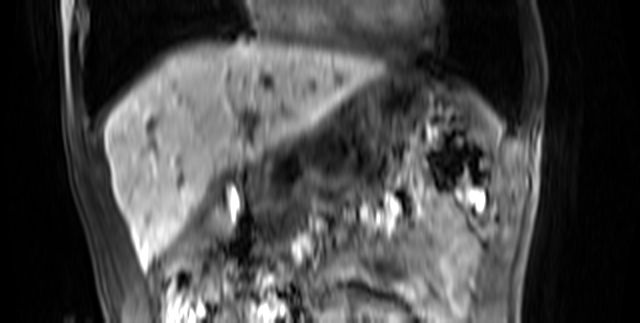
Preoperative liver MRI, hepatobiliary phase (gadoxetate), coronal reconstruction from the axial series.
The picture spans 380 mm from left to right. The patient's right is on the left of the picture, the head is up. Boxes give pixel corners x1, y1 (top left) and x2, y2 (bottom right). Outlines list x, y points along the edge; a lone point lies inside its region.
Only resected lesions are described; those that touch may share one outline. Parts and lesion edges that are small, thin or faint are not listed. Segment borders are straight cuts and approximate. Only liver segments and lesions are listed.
Couinaud segment II: (294, 80). Couinaud segment III is seen at (272, 129). Couinaud segment IV lies at (219, 83). Couinaud segment V: (149, 198). Couinaud segment VIII is seen at (141, 130).
No resected lesion lies on this slice.